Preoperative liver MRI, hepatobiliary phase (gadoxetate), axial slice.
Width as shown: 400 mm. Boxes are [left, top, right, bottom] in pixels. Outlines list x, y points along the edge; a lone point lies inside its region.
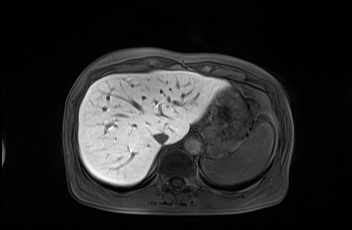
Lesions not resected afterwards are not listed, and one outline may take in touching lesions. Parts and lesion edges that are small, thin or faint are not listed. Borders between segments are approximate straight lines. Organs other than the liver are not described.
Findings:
- S1: (176, 131)
- S2: (185, 95)
- S4: (143, 89)
- S7: (120, 162)
- S8: (106, 112)
This slice passes through no resected lesion.